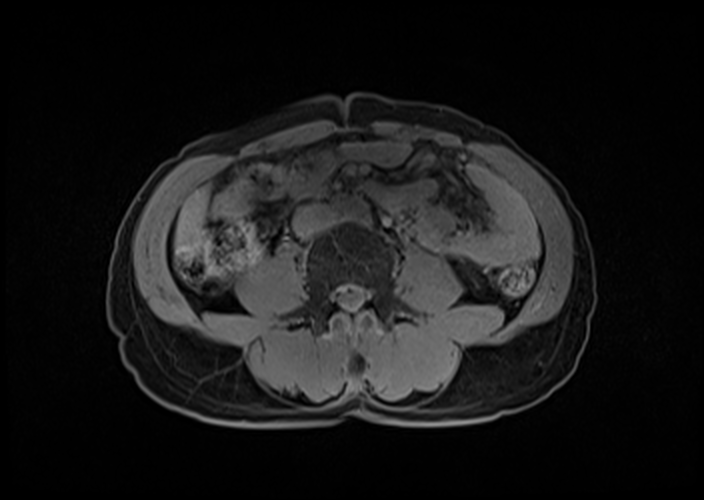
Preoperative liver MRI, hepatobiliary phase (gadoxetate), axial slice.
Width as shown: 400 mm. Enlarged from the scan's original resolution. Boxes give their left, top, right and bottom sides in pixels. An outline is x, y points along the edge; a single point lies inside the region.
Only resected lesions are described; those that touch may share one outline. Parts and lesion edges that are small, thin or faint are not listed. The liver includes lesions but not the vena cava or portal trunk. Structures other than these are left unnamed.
Located structures:
- Liver: (187, 229)
This slice passes through no resected lesion.